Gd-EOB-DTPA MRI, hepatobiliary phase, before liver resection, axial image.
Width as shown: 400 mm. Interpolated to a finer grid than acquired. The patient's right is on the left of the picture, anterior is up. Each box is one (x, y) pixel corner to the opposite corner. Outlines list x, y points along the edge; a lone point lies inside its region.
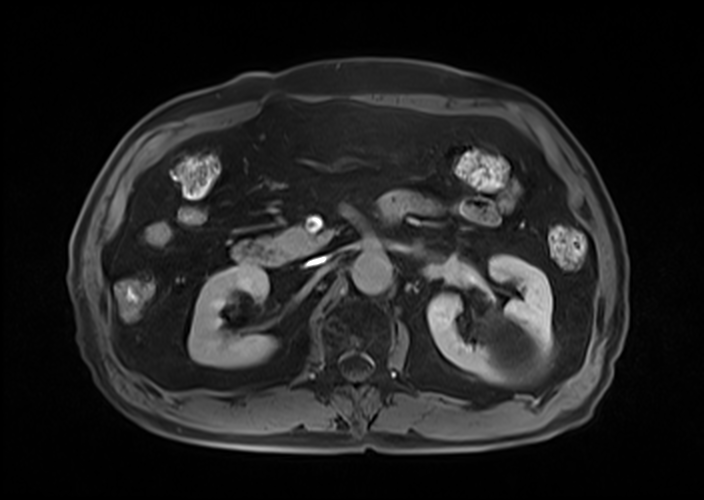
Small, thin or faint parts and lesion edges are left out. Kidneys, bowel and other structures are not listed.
{"right back muscle group (paraspinal)": "outline 302,390 311,390 320,406 326,405 328,396 343,398 351,408 351,419 346,421 338,413 333,431 304,429 298,423 285,431 254,433 204,425 184,411 186,402 245,408 256,400", "left back muscle group (paraspinal)": "outline 396,392 472,412 497,412 525,404 535,412 535,417 519,429 475,435 420,435 413,427 403,433 374,431 374,420 364,417 362,404 370,396 381,394 383,405 391,408"}